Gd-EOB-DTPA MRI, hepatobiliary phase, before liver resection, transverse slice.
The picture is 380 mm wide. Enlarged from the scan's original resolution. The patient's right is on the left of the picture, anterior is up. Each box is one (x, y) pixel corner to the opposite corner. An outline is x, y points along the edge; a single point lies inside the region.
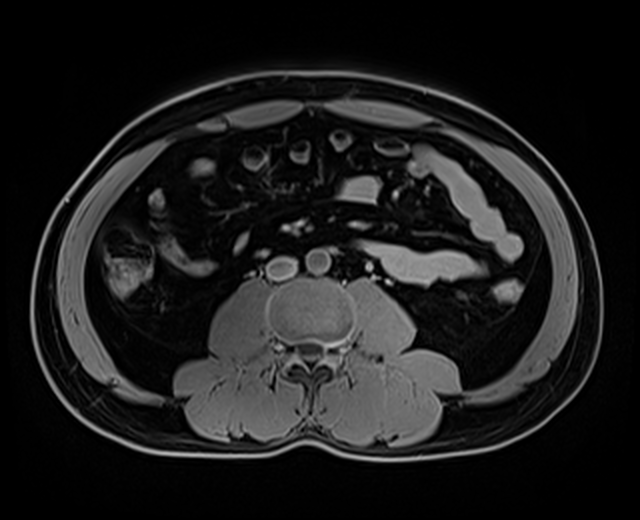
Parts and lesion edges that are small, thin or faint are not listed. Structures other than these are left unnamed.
The right paraspinal muscle group occupies (188, 372) to (305, 439). The left paraspinal muscle group occupies (318, 368) to (439, 441).